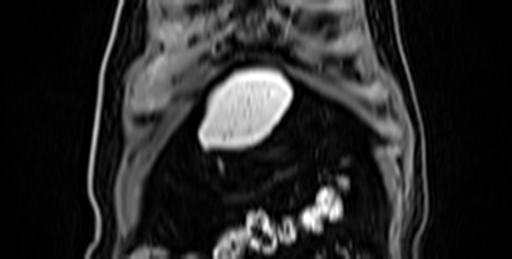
Preoperative liver MRI, hepatobiliary phase (gadoxetate), coronal reformat.
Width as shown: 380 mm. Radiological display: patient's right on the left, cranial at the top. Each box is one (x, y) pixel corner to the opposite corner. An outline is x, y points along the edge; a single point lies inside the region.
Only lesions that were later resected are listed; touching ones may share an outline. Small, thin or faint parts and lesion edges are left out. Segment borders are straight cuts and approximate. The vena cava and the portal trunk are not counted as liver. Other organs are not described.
The liver is seen at outline 236,69 281,69 293,90 287,102 291,108 285,110 281,120 256,145 246,145 244,149 208,149 205,153 198,130 204,120 204,106 210,104 208,94 228,81 230,78 226,74 234,73.
No resected lesion lies on this slice.